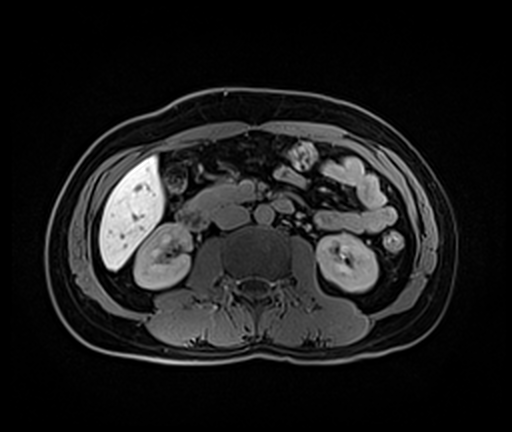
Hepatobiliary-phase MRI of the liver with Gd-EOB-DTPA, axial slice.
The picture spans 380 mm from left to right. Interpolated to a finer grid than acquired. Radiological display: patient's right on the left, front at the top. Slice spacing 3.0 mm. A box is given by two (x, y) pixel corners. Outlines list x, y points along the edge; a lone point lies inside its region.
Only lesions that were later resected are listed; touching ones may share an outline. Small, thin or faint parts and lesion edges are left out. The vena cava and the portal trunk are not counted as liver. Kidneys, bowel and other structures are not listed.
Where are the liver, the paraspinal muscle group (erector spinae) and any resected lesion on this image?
Liver: (100, 158)-(163, 269). The right paraspinal muscle group (erector spinae) is seen at (146, 300)-(253, 347). Left paraspinal muscle group (erector spinae): (258, 308)-(367, 345).